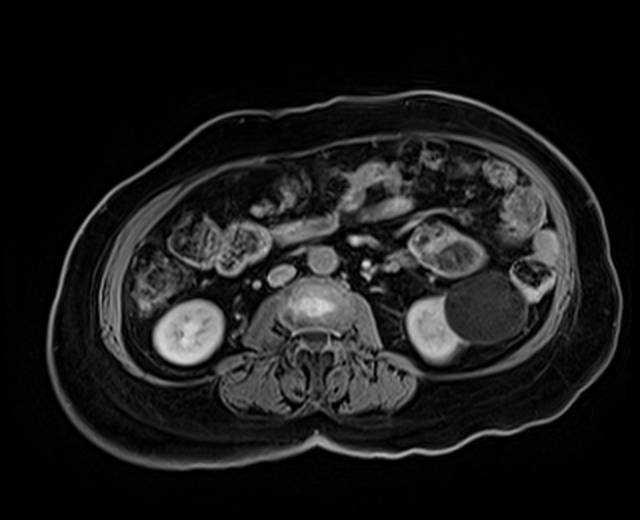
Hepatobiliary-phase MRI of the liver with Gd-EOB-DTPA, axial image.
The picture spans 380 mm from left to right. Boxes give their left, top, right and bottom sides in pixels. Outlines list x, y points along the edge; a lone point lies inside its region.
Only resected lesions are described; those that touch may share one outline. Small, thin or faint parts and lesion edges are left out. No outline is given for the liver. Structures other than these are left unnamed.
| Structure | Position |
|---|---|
| right back muscle group (paraspinal) | left=220, top=360, right=305, bottom=413 |
| left back muscle group (paraspinal) | left=326, top=366, right=415, bottom=413 |